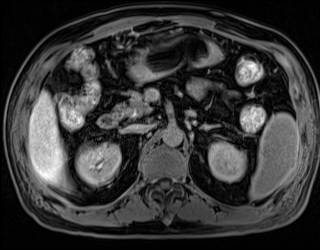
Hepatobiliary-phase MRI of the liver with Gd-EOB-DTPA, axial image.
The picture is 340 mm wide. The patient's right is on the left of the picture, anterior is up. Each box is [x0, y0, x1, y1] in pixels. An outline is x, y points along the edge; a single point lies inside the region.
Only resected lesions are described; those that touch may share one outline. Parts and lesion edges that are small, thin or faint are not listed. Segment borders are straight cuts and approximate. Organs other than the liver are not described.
{"segment 5": "[30, 90, 57, 139]", "segment 6": "[29, 136, 72, 190]"}